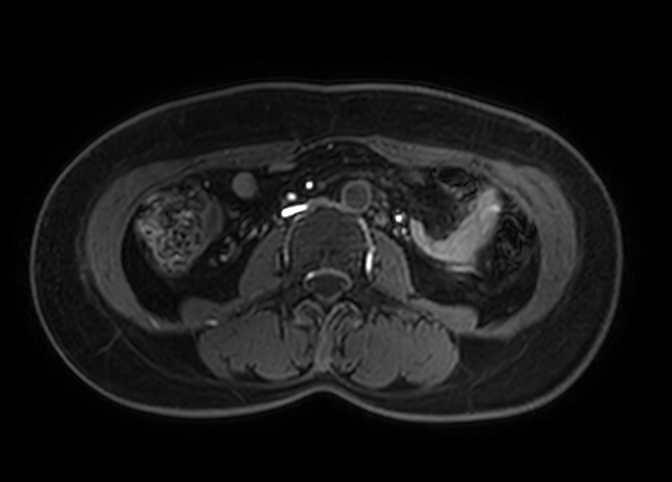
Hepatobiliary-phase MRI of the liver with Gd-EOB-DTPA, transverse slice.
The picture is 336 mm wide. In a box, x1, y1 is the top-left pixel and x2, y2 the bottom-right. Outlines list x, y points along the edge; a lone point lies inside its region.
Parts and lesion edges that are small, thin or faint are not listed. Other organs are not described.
On this slice:
- Right back muscle group (paraspinal): x1=198 y1=310 x2=313 y2=381
- Left back muscle group (paraspinal): x1=334 y1=314 x2=457 y2=387